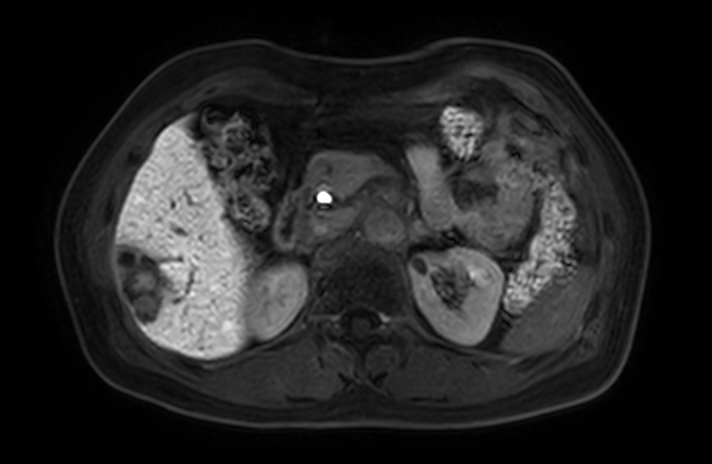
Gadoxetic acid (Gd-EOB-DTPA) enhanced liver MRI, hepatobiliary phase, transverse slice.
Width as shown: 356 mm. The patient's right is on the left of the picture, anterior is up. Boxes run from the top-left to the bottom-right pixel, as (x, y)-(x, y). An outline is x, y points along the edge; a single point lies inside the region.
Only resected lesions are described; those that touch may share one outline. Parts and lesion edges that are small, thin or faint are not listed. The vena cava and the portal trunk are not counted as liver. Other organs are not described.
{"liver": "(116, 124)-(245, 357)", "spleen": "(506, 270)-(589, 353)", "right paraspinal musculature": "(214, 342)-(357, 401)", "left paraspinal musculature": "(374, 346)-(521, 397)", "focal liver lesion": "(116, 244)-(179, 323); measuring 43 mm on this slice; hypointense to the surrounding liver"}